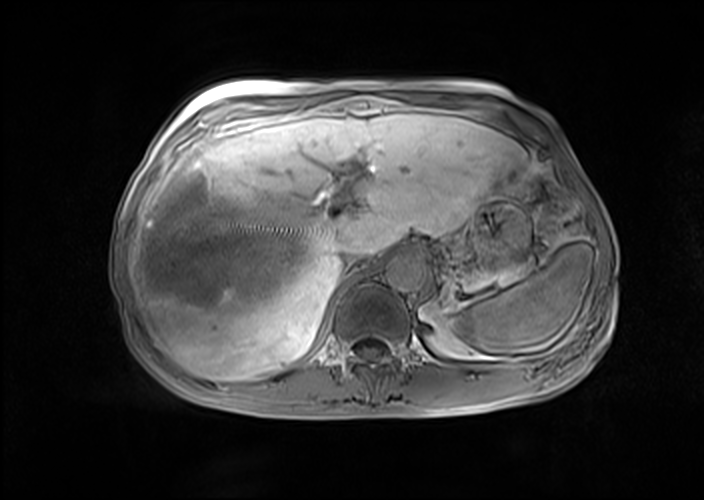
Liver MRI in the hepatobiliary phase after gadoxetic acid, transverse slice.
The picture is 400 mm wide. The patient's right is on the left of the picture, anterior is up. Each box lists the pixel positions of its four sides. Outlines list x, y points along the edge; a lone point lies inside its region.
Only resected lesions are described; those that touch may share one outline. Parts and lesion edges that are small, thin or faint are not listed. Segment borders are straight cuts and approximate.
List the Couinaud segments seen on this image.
Segments I, II, IV, VII and VIII.
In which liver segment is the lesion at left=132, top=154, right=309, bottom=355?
Segment VIII, partly also segment VII.
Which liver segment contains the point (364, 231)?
Segment I (caudate lobe).